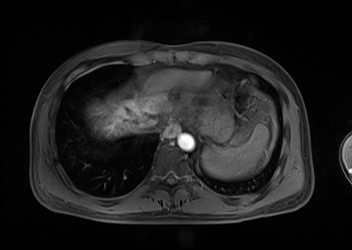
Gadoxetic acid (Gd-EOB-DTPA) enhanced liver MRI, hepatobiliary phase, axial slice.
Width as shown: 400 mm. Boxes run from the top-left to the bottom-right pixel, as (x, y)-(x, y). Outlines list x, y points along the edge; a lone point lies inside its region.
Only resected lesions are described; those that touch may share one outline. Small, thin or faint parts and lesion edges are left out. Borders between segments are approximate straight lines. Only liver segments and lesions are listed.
Segment 2: (149, 107). Segment 4 lies at (132, 105). Segment 7: (121, 124). Segment 8 is seen at (117, 111).